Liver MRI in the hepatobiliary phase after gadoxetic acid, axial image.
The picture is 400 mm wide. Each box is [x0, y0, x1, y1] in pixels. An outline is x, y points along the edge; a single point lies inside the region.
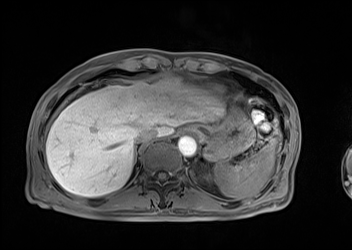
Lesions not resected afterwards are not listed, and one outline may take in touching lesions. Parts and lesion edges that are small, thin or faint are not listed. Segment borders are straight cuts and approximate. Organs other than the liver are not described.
Segment 1 occupies outline 163,124 169,124 170,125 172,125 174,127 174,128 169,134 165,135 164,136 160,136 159,135 159,133 158,132 158,129 157,128 157,127 160,125 162,125. Segment 2 occupies outline 165,81 171,81 185,87 195,88 201,93 205,93 217,99 224,106 221,116 217,119 208,120 188,119 175,126 169,123 159,125 160,119 156,83. Segment 4: outline 134,83 156,85 159,121 153,126 143,127 139,124 118,120 69,106 76,99 103,88 111,86 128,86. Segment 7: outline 127,140 134,142 130,173 125,182 117,190 96,197 79,196 64,188 50,169. Segment 8 occupies outline 68,106 118,121 139,125 140,127 142,127 142,129 129,139 49,168 48,159 46,156 47,136 55,119.